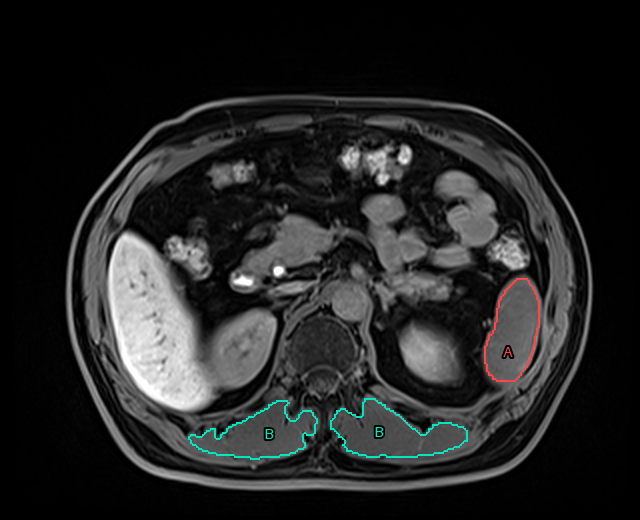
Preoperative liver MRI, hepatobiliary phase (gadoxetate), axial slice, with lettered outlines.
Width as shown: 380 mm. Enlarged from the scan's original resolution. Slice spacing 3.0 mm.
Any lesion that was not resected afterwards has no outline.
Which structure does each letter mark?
A: spleen
B: back muscle group (paraspinal)